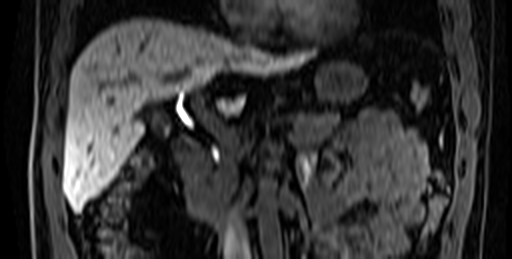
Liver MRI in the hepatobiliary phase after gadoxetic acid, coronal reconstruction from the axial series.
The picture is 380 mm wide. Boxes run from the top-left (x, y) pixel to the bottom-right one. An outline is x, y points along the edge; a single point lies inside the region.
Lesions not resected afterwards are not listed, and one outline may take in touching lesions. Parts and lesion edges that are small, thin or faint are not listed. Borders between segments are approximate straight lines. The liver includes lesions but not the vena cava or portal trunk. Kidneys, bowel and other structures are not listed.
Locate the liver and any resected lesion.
The liver is seen at outline 131,16 158,16 172,24 186,24 228,40 235,49 259,49 271,57 313,55 282,72 217,72 204,84 193,84 184,92 145,100 133,114 133,120 143,126 139,140 103,189 87,197 81,209 72,209 64,193 72,69 91,40 and box (216, 97) to (245, 116).
No resected lesion lies on this slice.